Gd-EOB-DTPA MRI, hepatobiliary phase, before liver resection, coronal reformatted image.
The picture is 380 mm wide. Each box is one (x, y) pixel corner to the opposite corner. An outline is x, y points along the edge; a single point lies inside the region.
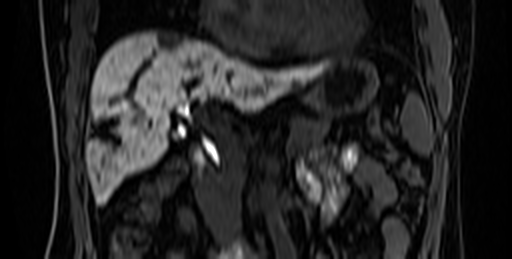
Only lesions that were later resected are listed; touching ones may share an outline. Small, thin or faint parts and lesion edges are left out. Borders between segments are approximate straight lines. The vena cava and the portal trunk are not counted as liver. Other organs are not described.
The liver is seen at outline 147,28 172,28 188,40 204,40 229,61 243,61 253,69 329,63 316,76 293,84 249,112 226,96 191,96 187,104 171,108 167,148 146,169 127,173 100,205 86,164 86,138 94,116 90,99 94,74 104,53 117,40. The spleen occupies (402, 93) to (433, 153). Liver lesion 1 lies at (86, 114) to (121, 145), lying in segment V, 32 mm across on this slice, hypointense relative to the liver. Liver lesion 2 occupies (156, 28) to (183, 48), in segment VIII, 21 mm across on this slice, hypointense to the surrounding liver.